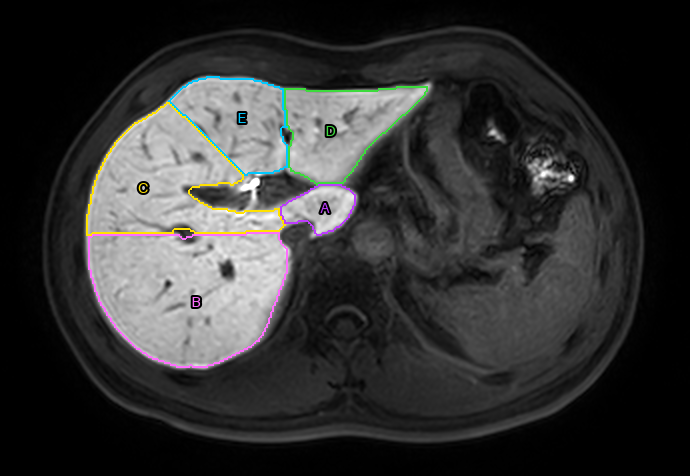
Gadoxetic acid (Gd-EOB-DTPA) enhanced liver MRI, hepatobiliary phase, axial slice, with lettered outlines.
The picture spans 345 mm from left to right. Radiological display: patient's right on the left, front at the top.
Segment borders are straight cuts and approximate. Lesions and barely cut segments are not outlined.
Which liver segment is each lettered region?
A: S1
B: S6
C: S5
D: S3
E: S4